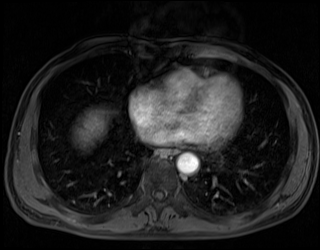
Gadoxetic acid (Gd-EOB-DTPA) enhanced liver MRI, hepatobiliary phase: 6 axial images, cranial to caudal.
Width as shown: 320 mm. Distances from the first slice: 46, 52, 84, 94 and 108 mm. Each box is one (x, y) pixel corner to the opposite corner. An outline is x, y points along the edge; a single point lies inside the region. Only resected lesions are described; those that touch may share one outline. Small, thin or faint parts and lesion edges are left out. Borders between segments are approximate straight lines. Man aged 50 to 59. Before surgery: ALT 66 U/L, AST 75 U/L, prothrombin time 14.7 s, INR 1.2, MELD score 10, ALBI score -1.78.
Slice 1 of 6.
Shows segment VIII.
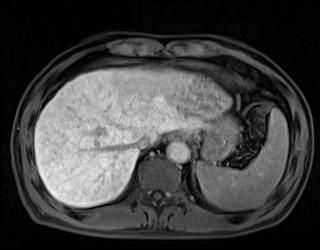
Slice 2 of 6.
Shows segments I, II, IV, VII and VIII. Liver lesion at (165, 76) to (231, 123), in segment II, longest diameter 67 mm here.
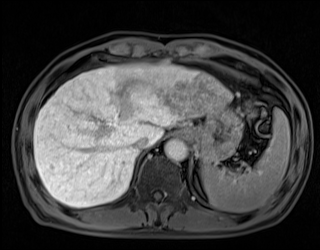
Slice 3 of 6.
Shows segments I, II, IV, VII and VIII. Liver lesion at (107, 72) to (231, 124), lying in segment II, partly also segment IV, measuring 125 mm on this slice, darker than the surrounding parenchyma.
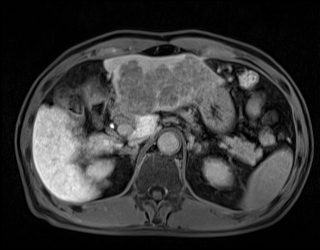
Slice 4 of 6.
Shows segments I, III, V and VI. Liver lesion at (115, 54) to (218, 113), located in segment III, measuring 103 mm on this slice, darker than the surrounding parenchyma.
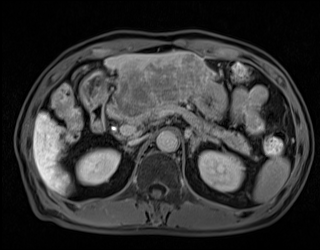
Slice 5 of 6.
Shows segments III, V and VI. Liver lesion at (107, 53) to (213, 121), lying in segment III, longest diameter 112 mm here.
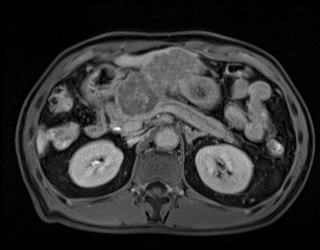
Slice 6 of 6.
Shows segments III and V. Liver lesion at outline 178,47 200,61 203,66 202,72 185,75 166,85 154,110 138,116 126,116 121,113 118,108 117,90 124,79 131,73 142,75 142,65 152,55, located in segment III, longest diameter 96 mm here, hypointense relative to the liver.
Impression: liver lesion in segment III, extending into segment II, up to 126 mm across; later resected. Pathology after resection: hepatocellular carcinoma. Pathology of the surrounding liver: fibrosis or cirrhosis.
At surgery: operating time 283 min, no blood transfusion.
No post-hepatectomy liver failure of grade B or C was recorded.